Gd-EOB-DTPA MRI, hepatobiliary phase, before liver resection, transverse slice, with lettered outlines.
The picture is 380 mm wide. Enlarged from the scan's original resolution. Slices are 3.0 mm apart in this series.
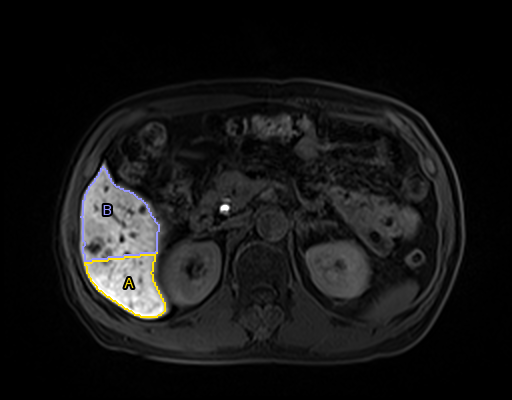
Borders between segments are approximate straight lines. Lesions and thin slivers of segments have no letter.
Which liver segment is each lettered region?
A: segment 6
B: segment 5